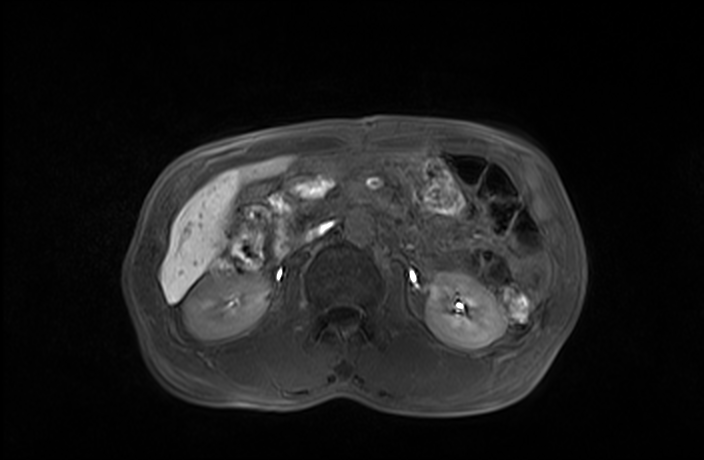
Hepatobiliary-phase MRI of the liver with Gd-EOB-DTPA, axial image.
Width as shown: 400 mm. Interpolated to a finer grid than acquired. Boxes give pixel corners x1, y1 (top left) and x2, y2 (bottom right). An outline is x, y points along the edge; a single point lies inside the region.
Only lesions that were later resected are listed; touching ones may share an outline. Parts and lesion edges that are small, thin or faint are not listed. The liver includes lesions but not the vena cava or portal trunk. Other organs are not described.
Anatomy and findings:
- Liver: outline 276,156 293,156 293,161 279,175 248,179 239,184 219,228 211,265 175,305 170,305 160,285 160,262 170,249 172,224 184,204 216,176
- Right paraspinal muscle group: (278, 364)
- Left paraspinal muscle group: x1=354 y1=336 x2=489 y2=397